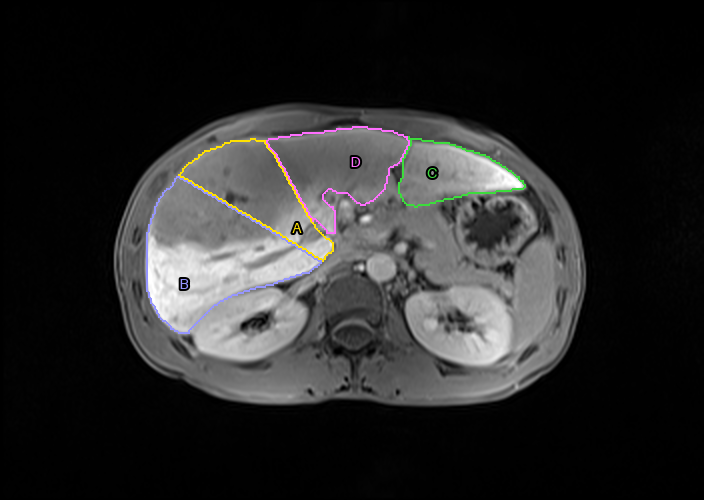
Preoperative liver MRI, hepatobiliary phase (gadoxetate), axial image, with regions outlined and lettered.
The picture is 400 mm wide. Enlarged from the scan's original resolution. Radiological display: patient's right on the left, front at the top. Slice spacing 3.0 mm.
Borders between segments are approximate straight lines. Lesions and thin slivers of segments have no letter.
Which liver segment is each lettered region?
A: segment V
B: segment VI
C: segment III
D: segment IV